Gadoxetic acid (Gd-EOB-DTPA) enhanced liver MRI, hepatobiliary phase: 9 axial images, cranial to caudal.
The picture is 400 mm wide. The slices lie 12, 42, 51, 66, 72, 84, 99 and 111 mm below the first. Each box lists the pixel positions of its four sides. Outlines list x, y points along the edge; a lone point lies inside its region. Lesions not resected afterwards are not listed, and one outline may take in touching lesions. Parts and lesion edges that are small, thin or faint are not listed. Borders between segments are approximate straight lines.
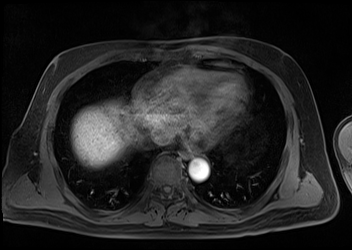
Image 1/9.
Seen here: S7 and S8.
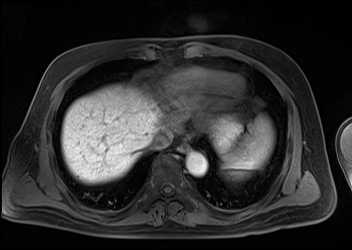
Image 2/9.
Seen here: S2, S4, S7 and S8.
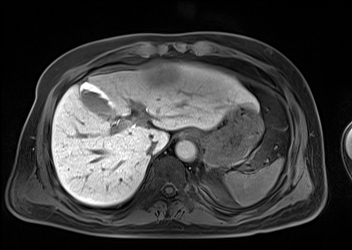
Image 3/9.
Seen here: S1, S2, S4, S7 and S8. Lesion at left=144, top=66, right=179, bottom=87, lying in S2, measuring 42 mm on this slice, hypointense to the surrounding liver.
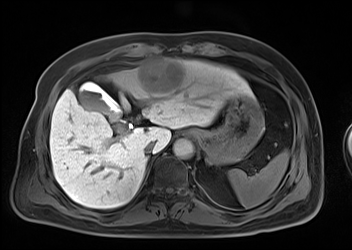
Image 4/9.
Seen here: S1, S3, S4, S5 and S6. Lesion at left=137, top=60, right=183, bottom=93, in S3, longest diameter 54 mm here, hypointense to the surrounding liver.
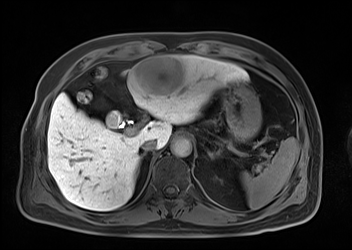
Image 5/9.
Seen here: S1, S3, S5 and S6. Lesion at left=134, top=57, right=183, bottom=94, in S3, measuring 58 mm on this slice, darker than the surrounding parenchyma.
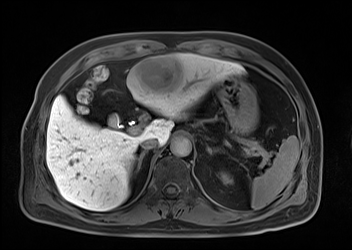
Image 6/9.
Seen here: S1, S3, S5 and S6. Lesion at left=135, top=58, right=182, bottom=92, in S3, measuring 55 mm on this slice, hypointense relative to the liver.
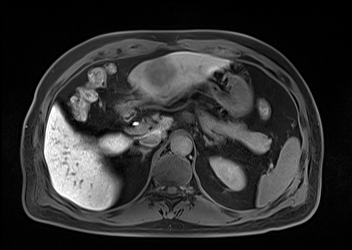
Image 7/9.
Seen here: S1, S3, S5 and S6. Lesion at left=143, top=60, right=174, bottom=85, located in S3, longest diameter 37 mm here, hypointense to the surrounding liver.
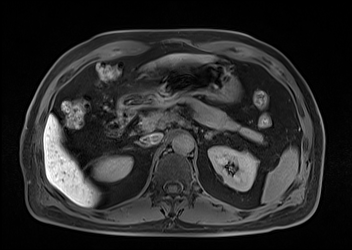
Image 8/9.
Seen here: S5 and S6.
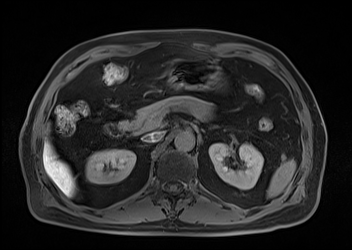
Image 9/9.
Seen here: the liver.
Summary: lesion in S3, extending into S2, up to 58 mm across; later resected. Pathology after resection: hepatocellular carcinoma.